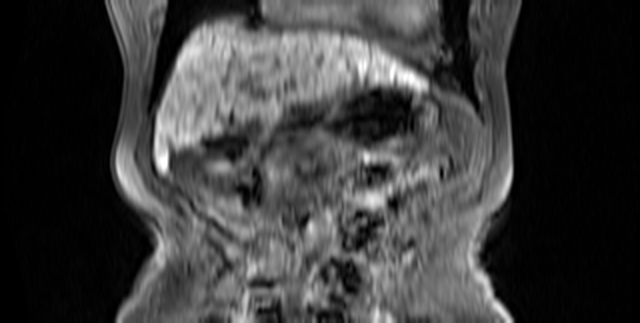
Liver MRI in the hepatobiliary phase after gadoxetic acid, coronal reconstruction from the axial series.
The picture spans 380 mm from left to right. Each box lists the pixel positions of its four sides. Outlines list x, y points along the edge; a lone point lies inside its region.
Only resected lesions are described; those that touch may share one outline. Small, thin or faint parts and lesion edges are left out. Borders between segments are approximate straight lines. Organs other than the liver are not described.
Segment II is seen at outline (281, 30) (338, 30) (341, 35) (358, 35) (360, 40) (372, 40) (374, 45) (388, 50) (409, 71) (419, 71) (429, 84) (289, 85) (288, 36) (280, 34). Segment III: outline (287, 85) (343, 86) (343, 89) (335, 90) (332, 95) (321, 95) (318, 100) (299, 100) (296, 105) (287, 105) (274, 120) (240, 119) (241, 111) (256, 109) (259, 86). Segment IV lies at outline (209, 20) (234, 20) (243, 30) (272, 30) (275, 35) (286, 35) (287, 84) (259, 85) (249, 92) (255, 96) (254, 110) (229, 115) (220, 130) (174, 145) (160, 115) (162, 102) (182, 46) (193, 30). Segment V occupies outline (159, 116) (163, 117) (169, 137) (169, 150) (167, 152) (167, 160) (164, 166) (158, 165) (156, 160) (156, 152) (154, 150) (154, 142) (156, 139) (156, 122).